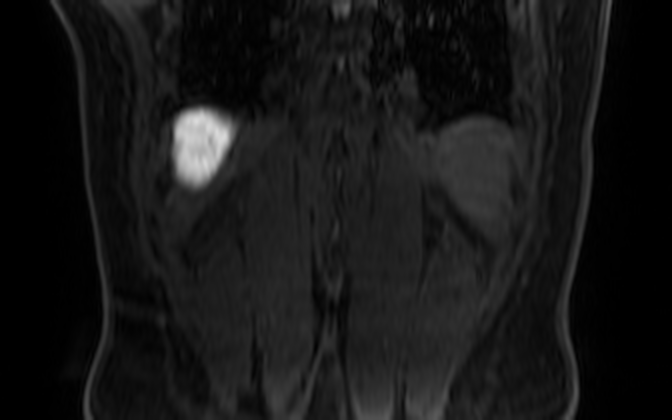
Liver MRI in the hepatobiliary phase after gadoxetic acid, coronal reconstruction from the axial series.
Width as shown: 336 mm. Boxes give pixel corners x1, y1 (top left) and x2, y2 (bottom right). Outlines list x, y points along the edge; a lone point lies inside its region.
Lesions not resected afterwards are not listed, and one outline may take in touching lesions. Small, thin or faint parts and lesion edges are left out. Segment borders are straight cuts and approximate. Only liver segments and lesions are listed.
Segment VI (right posterior section, inferior): outline 180,148 223,148 223,150 217,166 204,179 187,179 178,166. Segment VII (right posterior section, superior) lies at outline 187,112 210,112 226,124 229,129 229,138 225,146 180,147 178,125.